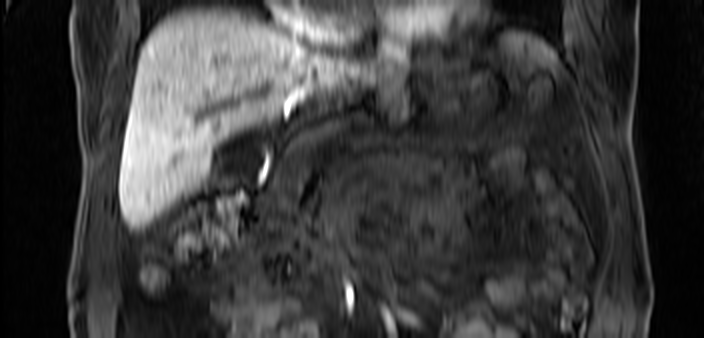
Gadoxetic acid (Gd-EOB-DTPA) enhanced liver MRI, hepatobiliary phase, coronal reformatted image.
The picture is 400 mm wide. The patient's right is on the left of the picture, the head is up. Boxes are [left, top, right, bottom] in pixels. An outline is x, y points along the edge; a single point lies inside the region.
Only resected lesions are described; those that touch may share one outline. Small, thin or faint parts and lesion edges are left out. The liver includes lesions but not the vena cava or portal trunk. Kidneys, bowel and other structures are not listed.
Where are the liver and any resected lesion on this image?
The liver lies at outline 187,5 228,5 231,11 241,11 271,32 280,32 305,53 368,63 373,77 369,83 349,83 346,89 305,94 276,115 249,120 246,126 229,131 213,143 209,172 200,184 179,194 148,221 127,221 120,204 120,165 140,54 160,22 172,11 184,11.
No lesion that was later resected is cut by this slice.